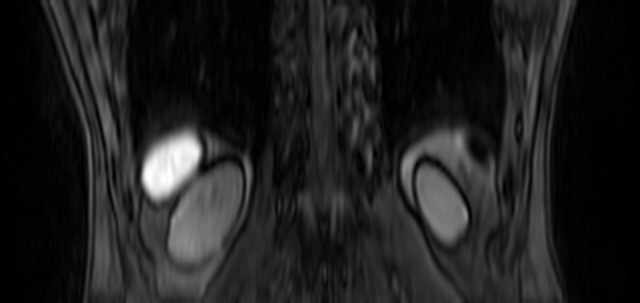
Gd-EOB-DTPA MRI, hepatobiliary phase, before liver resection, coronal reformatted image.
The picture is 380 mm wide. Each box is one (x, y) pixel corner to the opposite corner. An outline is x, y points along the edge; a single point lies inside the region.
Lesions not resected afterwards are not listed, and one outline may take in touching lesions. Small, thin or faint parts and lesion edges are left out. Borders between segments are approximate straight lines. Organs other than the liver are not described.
S6 lies at (167, 166).
No lesion that was later resected is cut by this slice.